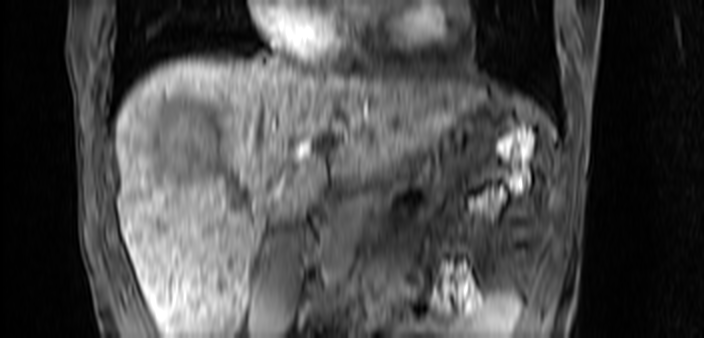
Gadoxetic acid (Gd-EOB-DTPA) enhanced liver MRI, hepatobiliary phase, coronal reconstruction from the axial series.
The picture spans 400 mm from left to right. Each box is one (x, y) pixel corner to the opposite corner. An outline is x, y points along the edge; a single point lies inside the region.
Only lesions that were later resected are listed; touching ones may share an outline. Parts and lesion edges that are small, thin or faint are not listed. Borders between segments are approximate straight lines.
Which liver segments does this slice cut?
Segments II, III, IV, V, VI, VII and VIII.
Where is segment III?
Outline 419,147 422,152 413,152 411,157 403,157 400,163 389,163 386,173 365,173 356,184 330,183 328,170 332,159 324,148.
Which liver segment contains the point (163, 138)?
Segment VII.
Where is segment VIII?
Outline 189,53 275,74 261,85 257,112 270,200 194,199 212,178 208,159 222,157 210,133 228,120 230,101 212,93 220,83 172,67.
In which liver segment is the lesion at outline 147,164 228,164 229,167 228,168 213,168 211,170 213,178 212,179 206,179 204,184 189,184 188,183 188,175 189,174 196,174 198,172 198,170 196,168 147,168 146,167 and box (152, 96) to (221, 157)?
Segment VII.
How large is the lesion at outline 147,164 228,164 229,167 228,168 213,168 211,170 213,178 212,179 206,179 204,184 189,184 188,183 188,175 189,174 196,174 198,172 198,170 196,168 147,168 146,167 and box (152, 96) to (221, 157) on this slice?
About 43 mm (largest piece).